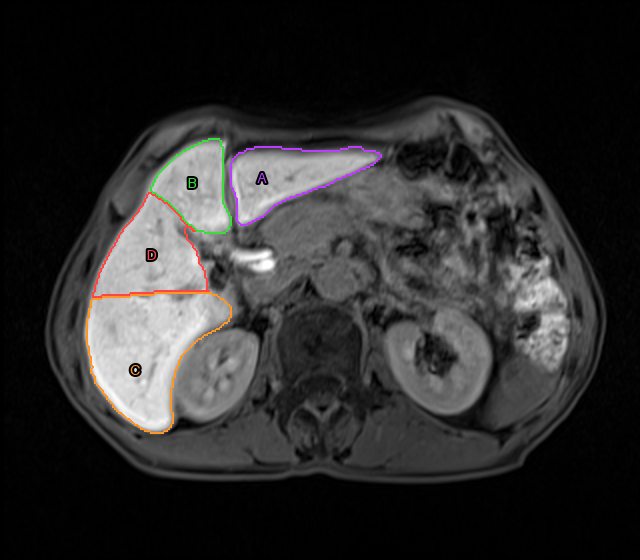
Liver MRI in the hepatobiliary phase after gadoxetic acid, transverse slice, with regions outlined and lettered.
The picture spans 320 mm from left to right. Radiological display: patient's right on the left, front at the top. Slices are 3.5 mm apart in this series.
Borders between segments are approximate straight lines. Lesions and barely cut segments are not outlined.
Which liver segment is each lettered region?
A: S3
B: S4
C: S6
D: S5